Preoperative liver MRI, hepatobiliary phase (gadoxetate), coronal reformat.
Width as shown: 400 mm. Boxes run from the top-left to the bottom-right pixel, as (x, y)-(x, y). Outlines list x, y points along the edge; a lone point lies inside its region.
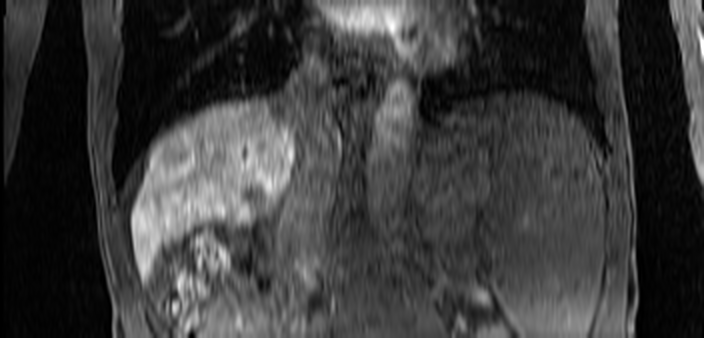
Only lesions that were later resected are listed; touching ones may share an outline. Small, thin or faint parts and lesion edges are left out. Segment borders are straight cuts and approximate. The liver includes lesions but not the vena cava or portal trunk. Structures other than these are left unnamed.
{"liver": "outline (247, 100) (262, 100) (275, 120) (284, 121) (297, 138) (285, 194) (276, 205) (267, 205) (260, 216) (242, 226) (213, 221) (210, 226) (185, 231) (182, 237) (157, 242) (159, 252) (151, 260) (151, 278) (143, 284) (134, 257) (132, 212) (152, 138) (164, 130) (167, 121) (200, 116) (217, 106) (244, 106)", "spleen": "outline (513, 106) (578, 121) (599, 159) (593, 178) (607, 225) (585, 337) (522, 337) (494, 294) (508, 283) (498, 254) (512, 241) (496, 230) (512, 223) (496, 217) (518, 209) (508, 188)"}